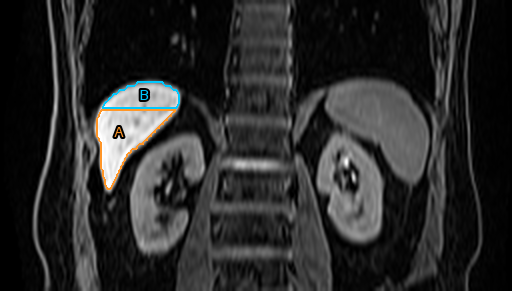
Gadoxetic acid (Gd-EOB-DTPA) enhanced liver MRI, hepatobiliary phase, coronal reconstruction from the axial series, with regions outlined and lettered.
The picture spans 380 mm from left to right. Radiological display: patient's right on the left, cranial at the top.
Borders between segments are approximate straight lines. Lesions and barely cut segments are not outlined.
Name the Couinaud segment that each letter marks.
A: S6
B: S7